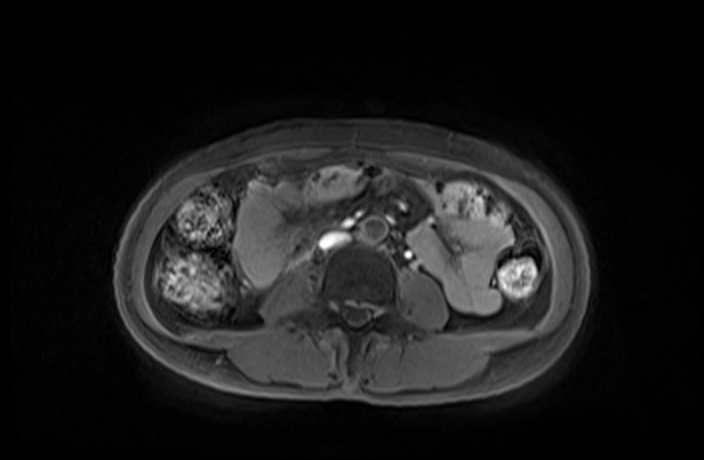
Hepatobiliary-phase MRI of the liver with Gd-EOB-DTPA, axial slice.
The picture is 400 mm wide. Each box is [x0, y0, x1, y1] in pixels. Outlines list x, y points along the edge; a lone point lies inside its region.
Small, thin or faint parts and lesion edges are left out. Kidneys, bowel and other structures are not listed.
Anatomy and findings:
- Right paraspinal muscle group (erector spinae): outline 282,332 297,332 302,342 311,340 331,348 333,371 327,383 258,379 248,375 232,359 234,348
- Left paraspinal muscle group (erector spinae): outline 422,338 467,344 481,350 487,356 487,363 473,377 447,385 391,389 376,389 370,385 368,352 374,346 403,348 404,342 419,342